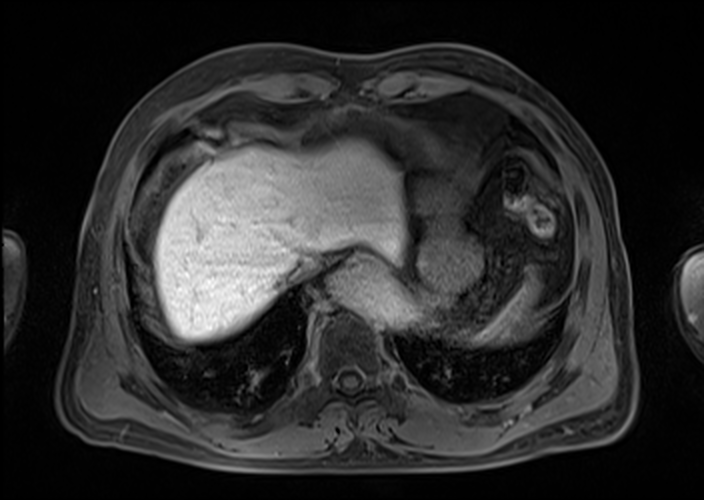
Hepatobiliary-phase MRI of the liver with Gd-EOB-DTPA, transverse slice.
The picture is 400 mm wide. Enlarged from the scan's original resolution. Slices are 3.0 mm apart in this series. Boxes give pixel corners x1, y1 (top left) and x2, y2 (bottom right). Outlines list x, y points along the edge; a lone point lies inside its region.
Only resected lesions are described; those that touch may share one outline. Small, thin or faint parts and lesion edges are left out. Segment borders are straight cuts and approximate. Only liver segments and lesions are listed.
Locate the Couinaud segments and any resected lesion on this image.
Couinaud segment II lies at outline 344,142 367,144 397,174 403,222 403,265 394,265 383,251 365,241 314,249 326,152. Couinaud segment IV occupies outline 244,148 267,148 292,156 327,150 313,249 294,251 168,209 180,188 202,166 223,160. Couinaud segment VII is seen at outline 264,288 271,288 271,297 259,311 243,325 213,337 190,339 180,335 172,327 164,307. Couinaud segment VIII: outline 168,210 299,253 293,265 280,273 271,287 164,305 156,273 156,246.
No resected lesion lies on this slice.